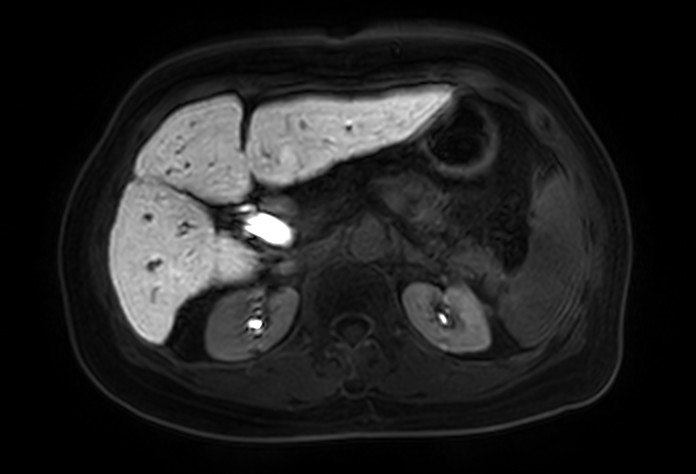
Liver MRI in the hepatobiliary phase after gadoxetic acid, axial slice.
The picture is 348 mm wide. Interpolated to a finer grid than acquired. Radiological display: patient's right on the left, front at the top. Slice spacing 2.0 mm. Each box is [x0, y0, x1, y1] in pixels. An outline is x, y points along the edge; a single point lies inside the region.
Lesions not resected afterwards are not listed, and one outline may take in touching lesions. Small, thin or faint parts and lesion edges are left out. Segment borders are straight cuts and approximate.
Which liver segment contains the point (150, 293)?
Segment VI (right posterior section, inferior).
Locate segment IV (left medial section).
Outline 224,94 233,94 239,100 239,151 249,160 251,187 237,203 212,203 164,121 182,106.
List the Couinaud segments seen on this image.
Segments III, IV, V and VI.
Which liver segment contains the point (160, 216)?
Segment V (right anterior section, inferior).